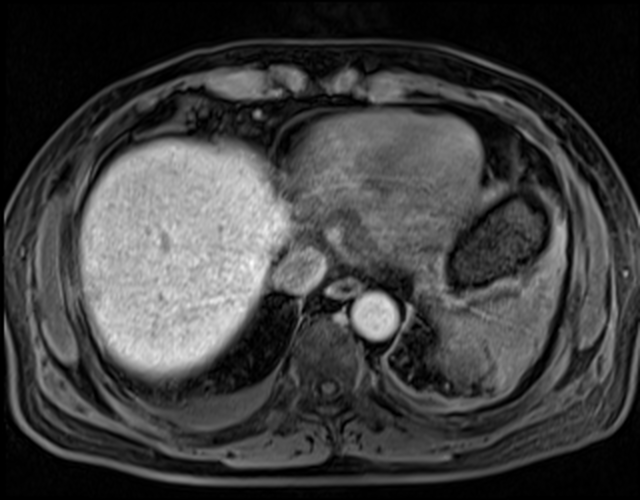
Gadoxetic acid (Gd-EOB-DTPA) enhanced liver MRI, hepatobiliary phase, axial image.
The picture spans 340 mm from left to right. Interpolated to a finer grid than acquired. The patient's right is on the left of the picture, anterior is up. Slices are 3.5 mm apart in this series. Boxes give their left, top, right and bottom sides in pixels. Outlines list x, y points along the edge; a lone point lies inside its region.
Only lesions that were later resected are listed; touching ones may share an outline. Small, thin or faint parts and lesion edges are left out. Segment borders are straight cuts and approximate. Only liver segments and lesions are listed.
{"segment IV": "outline (158, 142) (235, 148) (255, 160) (283, 222) (279, 241) (271, 248) (267, 261) (222, 241) (137, 185) (108, 171) (122, 156)", "segment VII": "left=88, top=280, right=261, bottom=371", "segment VIII": "outline (108, 172) (137, 186) (222, 242) (267, 262) (263, 277) (86, 291) (82, 226) (90, 198)", "lesion": "left=84, top=268, right=107, bottom=307; lying in segments VII and VIII; longest diameter 22 mm here"}